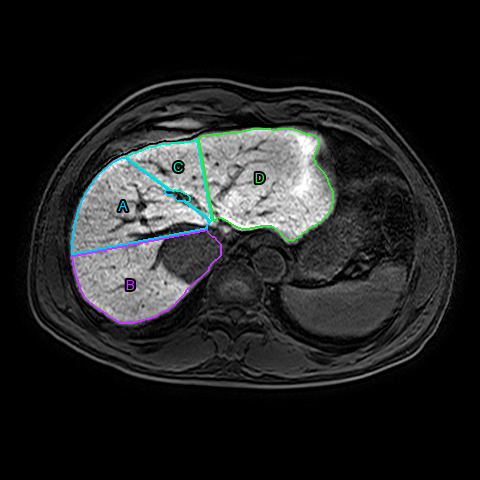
Liver MRI in the hepatobiliary phase after gadoxetic acid, transverse slice, with regions outlined and lettered.
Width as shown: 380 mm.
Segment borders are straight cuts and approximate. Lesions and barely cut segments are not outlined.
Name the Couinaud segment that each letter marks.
A: Couinaud segment VIII
B: Couinaud segment VII
C: Couinaud segment IV
D: Couinaud segment II